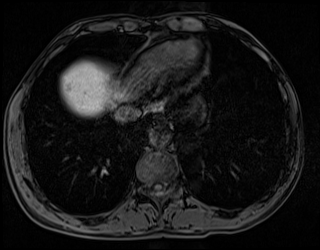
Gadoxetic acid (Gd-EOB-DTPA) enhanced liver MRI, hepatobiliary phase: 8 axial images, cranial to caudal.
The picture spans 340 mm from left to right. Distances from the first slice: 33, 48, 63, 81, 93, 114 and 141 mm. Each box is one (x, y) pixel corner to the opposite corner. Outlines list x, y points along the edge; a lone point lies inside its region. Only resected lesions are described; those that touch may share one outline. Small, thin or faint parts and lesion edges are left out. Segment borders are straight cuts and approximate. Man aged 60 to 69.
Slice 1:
Cuts segments IV and VIII.
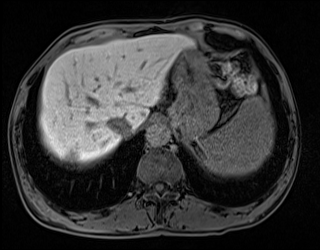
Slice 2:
Cuts segments I, II, IV, VII and VIII. Liver lesion 1 at (64, 150) to (79, 163), lying in segment VII, measuring 17 mm on this slice, hypointense relative to the liver.
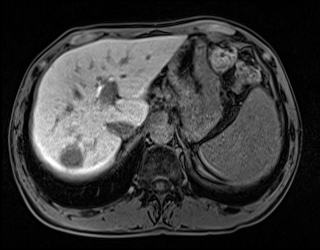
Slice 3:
Cuts segments I, II, IV, VII and VIII. Liver lesion 1 at (59, 141) to (86, 170), lying in segment VII, 34 mm across on this slice, hypointense relative to the liver.
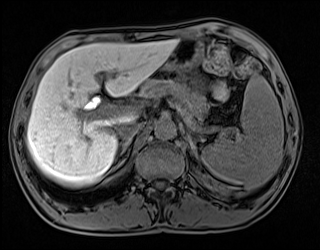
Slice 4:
Cuts segments I, III, IV, V and VI.
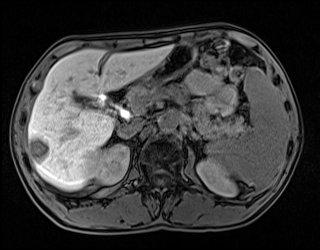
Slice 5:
Cuts segments III, IV, V and VI. Liver lesion 2 at (29, 134) to (49, 164), in segment VI, longest diameter 33 mm here, hypointense relative to the liver.
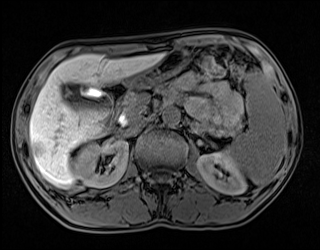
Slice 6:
Cuts segments III, IV, V and VI. Liver lesion 2 at (32, 140) to (46, 158), located in segment VI, longest diameter 20 mm here, hypointense relative to the liver.
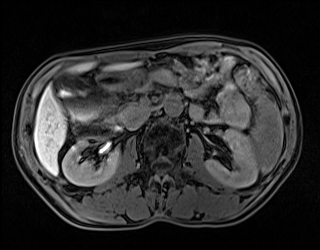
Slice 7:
Cuts the liver.
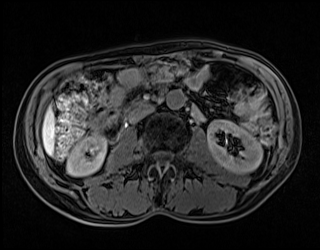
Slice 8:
Cuts the liver.
Summary: liver lesion 1 in segment VII, up to 34 mm across; liver lesion 2 in segment VI, up to 34 mm across; later resected. Pathology after resection: hepatocellular carcinoma. Pathology of the surrounding liver: fibrosis or cirrhosis.